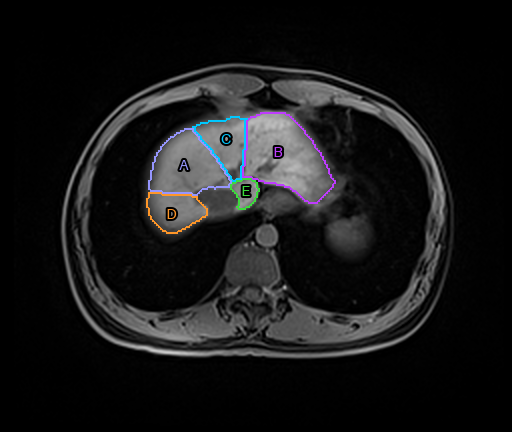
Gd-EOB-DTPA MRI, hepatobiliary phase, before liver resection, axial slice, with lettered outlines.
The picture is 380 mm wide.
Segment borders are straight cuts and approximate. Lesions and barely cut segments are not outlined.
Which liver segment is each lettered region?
A: segment VIII (right anterior section, superior)
B: segment II (left lateral section, superior)
C: segment IV (left medial section)
D: segment VII (right posterior section, superior)
E: segment I (caudate lobe)